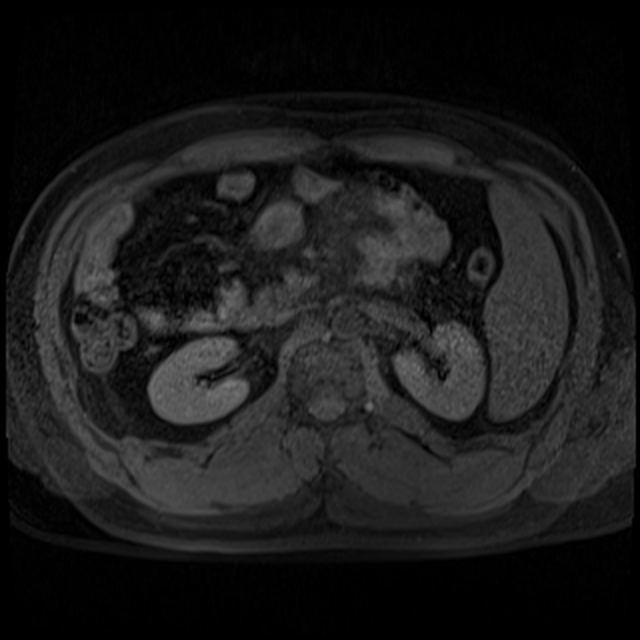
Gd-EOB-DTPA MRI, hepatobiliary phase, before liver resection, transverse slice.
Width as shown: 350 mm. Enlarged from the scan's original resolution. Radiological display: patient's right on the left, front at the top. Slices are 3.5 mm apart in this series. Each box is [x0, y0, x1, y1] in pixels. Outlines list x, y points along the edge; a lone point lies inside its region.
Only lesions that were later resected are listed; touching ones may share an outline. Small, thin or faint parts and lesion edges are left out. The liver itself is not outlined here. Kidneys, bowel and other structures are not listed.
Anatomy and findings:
- Spleen: outline 500,182 511,184 533,206 555,252 565,290 565,335 555,369 533,401 515,417 496,421 490,415 492,360 484,312 506,267 504,236 492,199 492,190
- Right paraspinal muscle group (erector spinae): outline 270,418 283,422 279,428 282,436 293,430 315,434 319,440 317,473 304,481 297,493 237,513 186,515 154,509 128,491 128,484 152,458 191,460 209,468 230,450 253,440
- Left paraspinal muscle group (erector spinae): outline 358,426 370,438 379,436 382,430 395,430 442,462 451,462 456,456 476,450 507,452 523,466 525,489 507,505 467,515 426,513 411,505 384,501 352,481 334,461 338,434